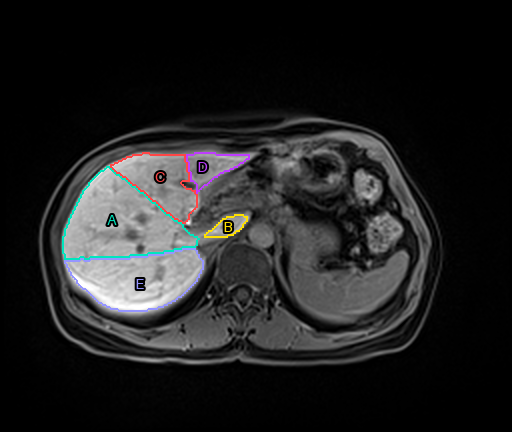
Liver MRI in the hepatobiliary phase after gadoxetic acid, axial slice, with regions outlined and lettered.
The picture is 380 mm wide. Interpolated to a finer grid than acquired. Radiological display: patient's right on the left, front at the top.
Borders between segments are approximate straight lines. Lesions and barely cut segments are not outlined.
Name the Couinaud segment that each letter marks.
A: S8
B: S1
C: S4
D: S3
E: S7